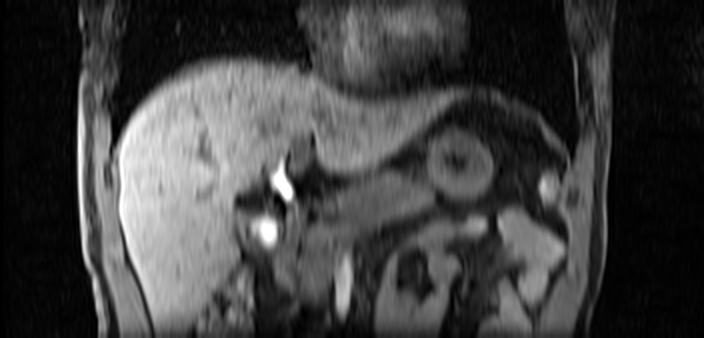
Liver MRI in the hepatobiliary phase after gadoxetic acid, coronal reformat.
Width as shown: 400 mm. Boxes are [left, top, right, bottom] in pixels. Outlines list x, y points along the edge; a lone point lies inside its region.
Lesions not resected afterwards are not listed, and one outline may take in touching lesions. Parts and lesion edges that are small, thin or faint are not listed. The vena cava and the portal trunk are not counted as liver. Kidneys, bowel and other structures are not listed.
Located structures:
- Liver: outline 201,58 286,58 267,67 328,79 329,88 349,100 453,98 420,131 368,168 339,173 320,162 314,136 292,142 278,163 235,196 231,236 237,257 211,291 205,315 195,318 187,337 156,337 120,215 120,143 148,96
No resected lesion lies on this slice.